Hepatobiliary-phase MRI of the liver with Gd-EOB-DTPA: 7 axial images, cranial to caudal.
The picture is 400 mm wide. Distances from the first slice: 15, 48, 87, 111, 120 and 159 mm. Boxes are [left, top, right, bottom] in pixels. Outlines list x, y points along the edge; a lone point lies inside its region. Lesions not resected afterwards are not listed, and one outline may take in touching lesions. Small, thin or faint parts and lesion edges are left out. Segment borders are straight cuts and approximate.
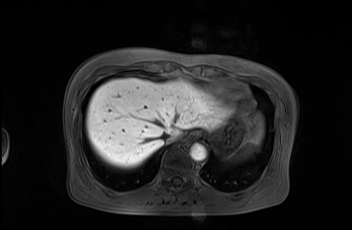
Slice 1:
Cuts Couinaud segments I, II, IV, VII and VIII.
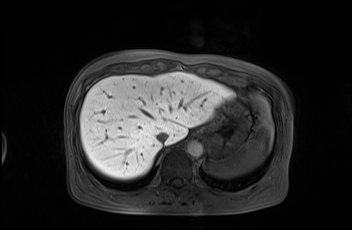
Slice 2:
Cuts Couinaud segments I, II, IV, VII and VIII.
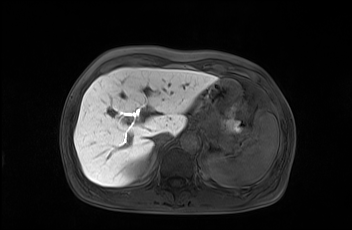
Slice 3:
Cuts Couinaud segments I, III, IV, VII and VIII.
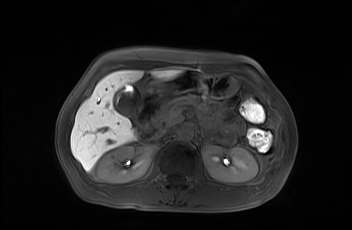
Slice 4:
Cuts Couinaud segments III, IV, V and VI.
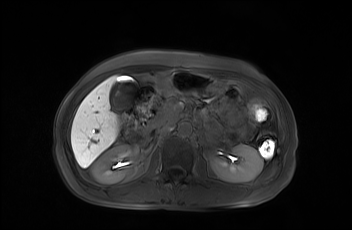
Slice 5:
Cuts Couinaud segments V and VI. Focal liver lesion at [94, 123, 99, 129], located in Couinaud segment V, measuring 8 mm on this slice.
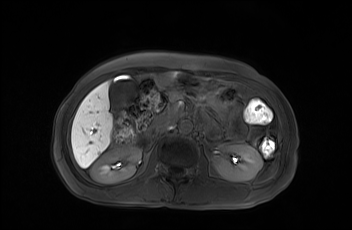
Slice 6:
Cuts Couinaud segments V and VI. Focal liver lesion at [92, 122, 101, 128], lying in Couinaud segment V, measuring 12 mm on this slice.
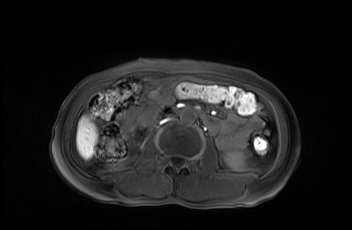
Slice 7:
Cuts the liver.
Overall: focal liver lesion in Couinaud segment V, up to 12 mm across; later resected. Pathology result on record: focal nodular hyperplasia.